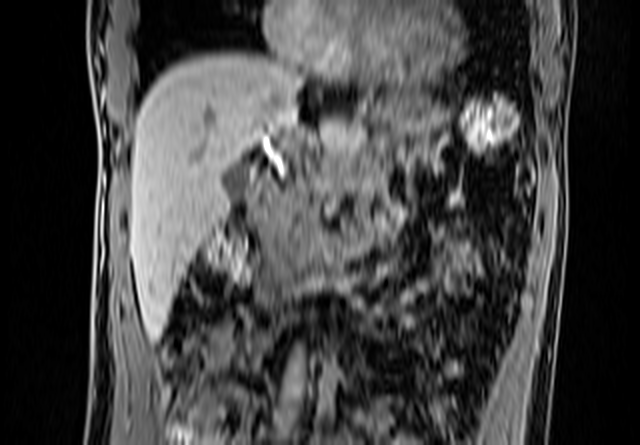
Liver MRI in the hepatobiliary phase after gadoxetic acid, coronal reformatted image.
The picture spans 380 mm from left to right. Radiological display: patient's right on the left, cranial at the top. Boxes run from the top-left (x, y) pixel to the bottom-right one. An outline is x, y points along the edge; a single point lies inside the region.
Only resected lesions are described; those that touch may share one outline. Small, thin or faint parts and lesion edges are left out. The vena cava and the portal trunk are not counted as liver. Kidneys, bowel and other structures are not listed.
On this slice:
- Liver: outline 202,51 247,51 249,56 294,71 301,77 295,120 283,130 273,130 270,141 244,146 235,165 221,173 229,198 229,216 197,244 165,314 165,327 158,338 149,338 144,332 136,264 130,251 134,122 140,102 160,72 184,56 200,56 and point (335, 138)
This slice passes through no resected lesion.